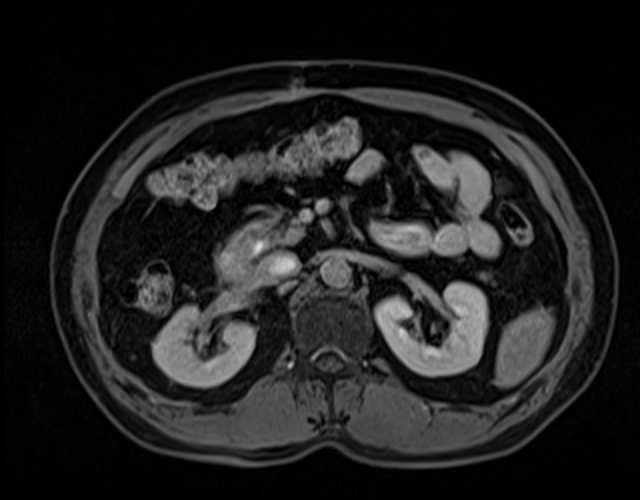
Liver MRI in the hepatobiliary phase after gadoxetic acid, transverse slice.
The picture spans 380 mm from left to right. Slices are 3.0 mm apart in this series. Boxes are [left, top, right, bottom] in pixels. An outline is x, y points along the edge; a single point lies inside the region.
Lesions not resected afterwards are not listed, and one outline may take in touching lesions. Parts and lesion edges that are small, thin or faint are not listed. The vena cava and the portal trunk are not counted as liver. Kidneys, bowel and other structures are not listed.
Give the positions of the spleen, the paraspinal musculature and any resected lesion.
The spleen is seen at outline 536,312 545,314 553,324 549,339 531,369 521,379 504,385 496,371 500,342 504,341 508,328 516,320. Right paraspinal musculature: outline 306,378 321,382 323,413 319,414 311,435 301,441 261,445 237,441 220,443 184,435 170,425 170,420 176,416 225,418 238,404 276,380 285,380 297,390. The left paraspinal musculature occupies outline 340,380 364,388 368,382 381,384 419,402 430,414 483,416 491,427 479,437 443,451 400,451 362,443 346,429 350,416 343,411 336,413. The hepatic lesion lies at outline 272,252 291,252 295,254 299,260 297,273 282,277 277,281 264,279 262,275 262,262, 24 mm across on this slice.